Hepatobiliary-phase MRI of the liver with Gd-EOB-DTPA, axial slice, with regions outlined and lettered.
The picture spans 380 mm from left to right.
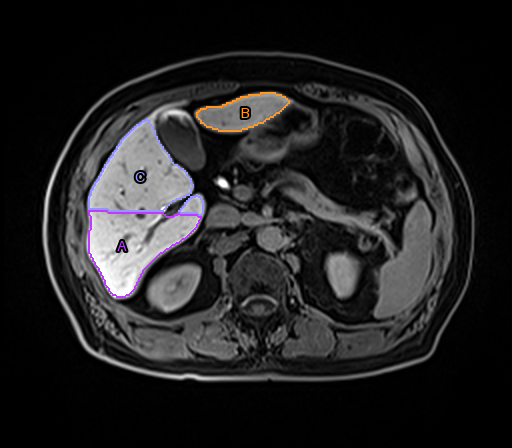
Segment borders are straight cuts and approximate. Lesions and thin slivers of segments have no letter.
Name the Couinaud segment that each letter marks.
A: S6
B: S3
C: S5